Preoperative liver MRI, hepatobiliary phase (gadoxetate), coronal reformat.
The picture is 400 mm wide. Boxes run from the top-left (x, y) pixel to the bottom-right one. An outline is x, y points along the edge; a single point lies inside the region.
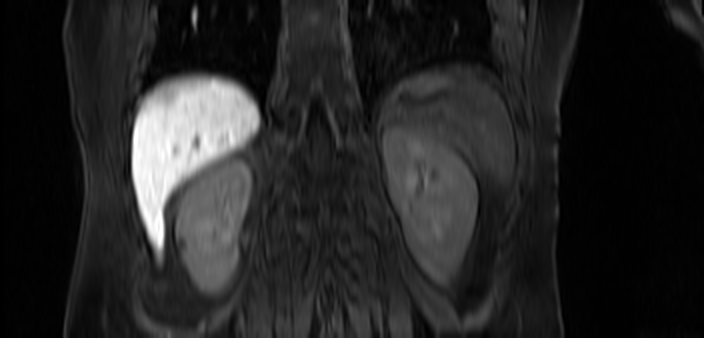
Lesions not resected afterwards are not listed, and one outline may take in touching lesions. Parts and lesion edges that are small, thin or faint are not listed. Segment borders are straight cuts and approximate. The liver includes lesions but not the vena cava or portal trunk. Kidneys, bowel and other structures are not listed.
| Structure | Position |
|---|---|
| liver | outline 173,74 224,74 227,79 236,79 239,88 257,107 259,125 236,152 219,157 216,163 207,163 175,186 163,202 165,252 156,252 140,215 132,178 132,133 138,125 136,117 146,96 161,79 170,79 |
| spleen | outline 463,79 487,85 505,112 512,168 493,168 488,162 486,138 476,131 463,131 450,115 408,114 409,100 438,100 452,93 442,85 460,85 |
This slice passes through no resected lesion.